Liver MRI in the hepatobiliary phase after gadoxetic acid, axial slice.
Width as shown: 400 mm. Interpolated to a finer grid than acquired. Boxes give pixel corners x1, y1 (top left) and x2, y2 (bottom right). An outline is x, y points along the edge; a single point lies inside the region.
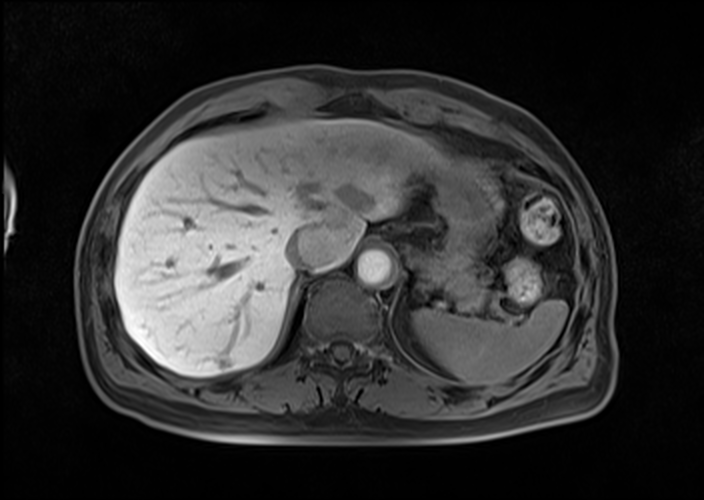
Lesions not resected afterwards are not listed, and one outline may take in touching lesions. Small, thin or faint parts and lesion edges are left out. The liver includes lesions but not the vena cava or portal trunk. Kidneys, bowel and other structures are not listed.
Liver: outline 338,118 393,126 431,148 397,186 401,211 366,219 343,263 336,255 312,269 300,257 298,234 289,236 285,259 293,281 283,321 255,363 215,375 162,365 128,335 114,287 120,228 138,186 184,142. Spleen: outline 544,302 559,302 567,310 557,335 527,367 485,383 470,383 454,375 418,333 418,318 426,310 458,320 519,328. The liver lesion lies at outline 342,184 359,186 377,203 359,216 359,231 353,245 338,253 335,259 312,269 300,257 296,228 307,224 318,213 318,206 333,198, measuring 54 mm on this slice.